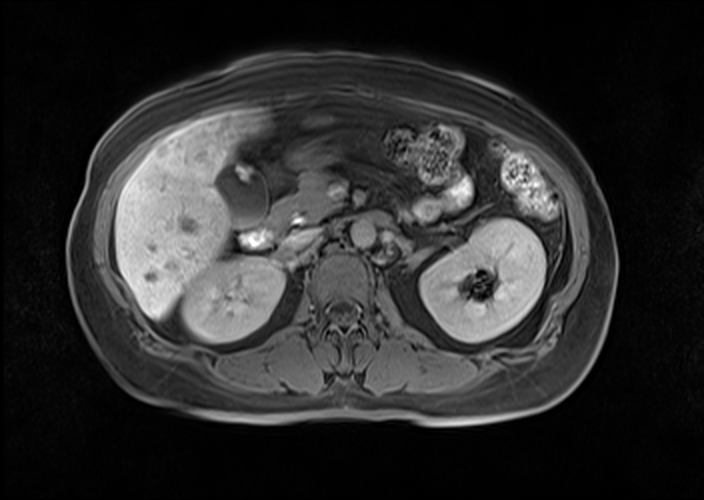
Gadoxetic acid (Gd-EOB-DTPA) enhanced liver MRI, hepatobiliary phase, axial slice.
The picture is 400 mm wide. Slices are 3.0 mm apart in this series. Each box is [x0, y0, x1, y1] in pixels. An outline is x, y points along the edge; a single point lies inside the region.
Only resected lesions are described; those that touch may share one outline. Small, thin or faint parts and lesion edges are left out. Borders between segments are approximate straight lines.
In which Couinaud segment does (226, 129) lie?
S4.
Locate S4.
Outline 244,106 263,106 271,118 271,123 267,129 246,135 227,156 227,161 222,161 220,154 210,143 200,118 226,108.
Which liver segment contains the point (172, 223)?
S5.
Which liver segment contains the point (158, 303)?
S6.
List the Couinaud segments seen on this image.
S4, S5 and S6.